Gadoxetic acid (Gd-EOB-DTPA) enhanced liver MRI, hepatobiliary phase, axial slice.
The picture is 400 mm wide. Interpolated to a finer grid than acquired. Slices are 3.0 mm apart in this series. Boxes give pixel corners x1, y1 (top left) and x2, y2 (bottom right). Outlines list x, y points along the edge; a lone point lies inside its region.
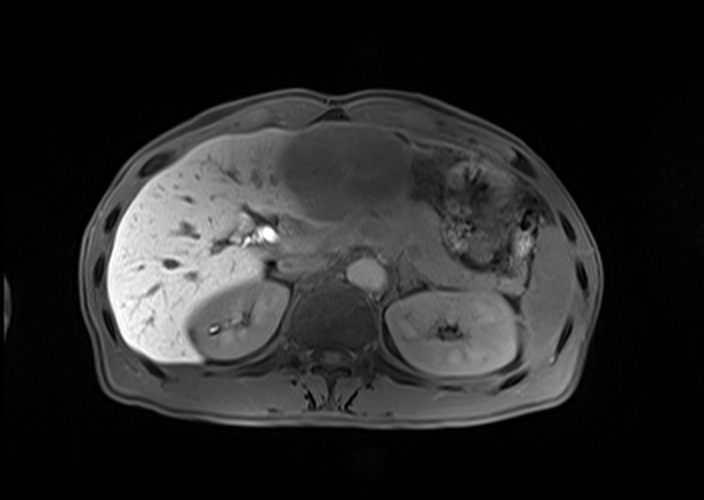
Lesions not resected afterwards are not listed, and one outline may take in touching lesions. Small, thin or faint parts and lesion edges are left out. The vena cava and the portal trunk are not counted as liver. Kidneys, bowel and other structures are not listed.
Liver: outline 316,122 387,128 411,144 417,156 409,170 413,203 345,229 300,221 279,207 256,213 244,203 239,223 223,234 223,245 251,252 261,271 202,305 191,318 189,341 203,361 154,361 124,343 108,301 106,268 118,224 144,184 212,136 307,130. Spleen: x1=524 y1=228 x2=565 y2=345. The right paraspinal muscle group is seen at x1=170 y1=368 x2=323 y2=411. The left paraspinal muscle group occupies x1=334 y1=370 x2=485 y2=413. The hepatic lesion occupies x1=278 y1=122 x2=417 y2=225, longest diameter 80 mm here, hypointense relative to the liver.